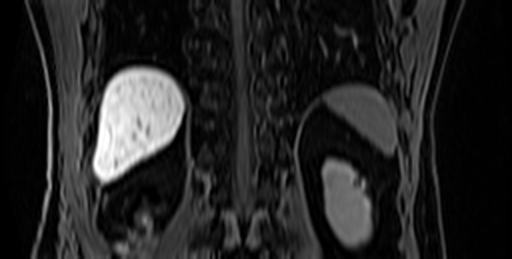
Gd-EOB-DTPA MRI, hepatobiliary phase, before liver resection, coronal reformat.
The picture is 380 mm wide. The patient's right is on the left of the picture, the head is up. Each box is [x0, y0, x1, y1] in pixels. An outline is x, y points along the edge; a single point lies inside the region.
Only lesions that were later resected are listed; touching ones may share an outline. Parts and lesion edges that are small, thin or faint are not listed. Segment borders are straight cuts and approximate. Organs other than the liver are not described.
{"segment VI": "outline 102,105 183,105 183,108 181,120 166,145 150,153 148,157 135,161 116,177 103,181 94,168", "segment VII": "outline 124,69 157,69 159,73 166,73 177,86 183,104 102,104 110,82"}